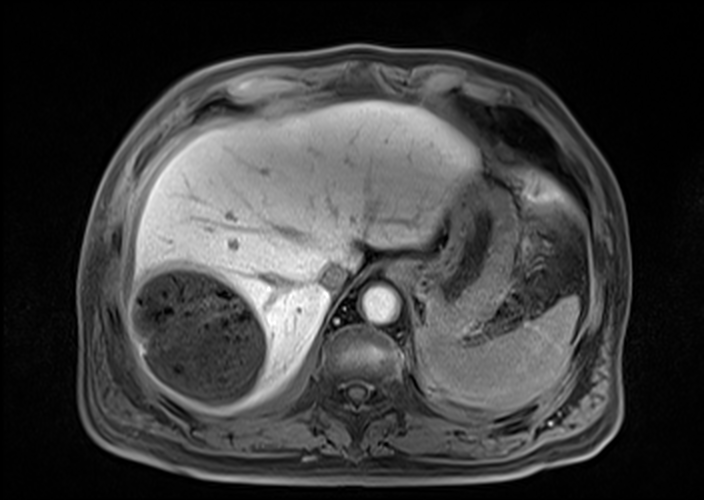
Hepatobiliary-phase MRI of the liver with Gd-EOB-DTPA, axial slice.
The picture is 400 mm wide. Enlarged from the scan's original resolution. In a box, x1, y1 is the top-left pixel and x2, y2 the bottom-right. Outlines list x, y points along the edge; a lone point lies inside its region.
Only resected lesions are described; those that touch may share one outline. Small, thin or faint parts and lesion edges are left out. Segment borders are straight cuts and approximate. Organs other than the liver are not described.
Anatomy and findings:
- S1: x1=332 y1=246 x2=363 y2=273
- S2: outline 402,106 421,108 457,130 475,148 477,167 457,188 443,208 433,233 423,243 376,247 362,240
- S4: outline 356,102 389,102 401,104 401,109 363,239 353,245 342,245 333,253 312,245 168,165 208,130 234,122 275,120
- S7: x1=128 y1=282 x2=329 y2=411
- S8: outline 166,166 331,254 329,267 317,281 134,281 140,220 148,196
- Liver lesion: x1=128 y1=266 x2=267 y2=407; located in S7; measuring 90 mm on this slice; darker than the surrounding parenchyma